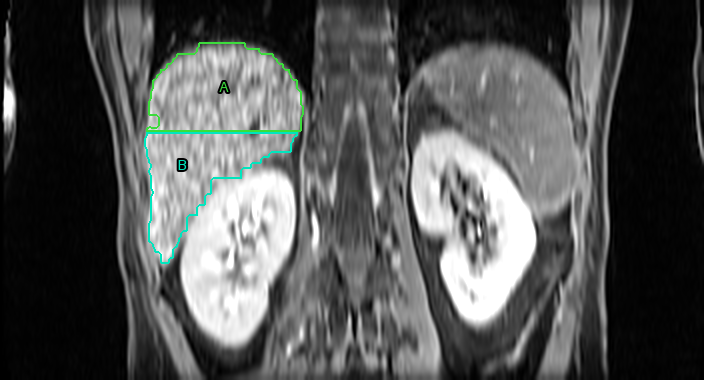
Gadoxetic acid (Gd-EOB-DTPA) enhanced liver MRI, hepatobiliary phase, coronal reformat, with regions outlined and lettered.
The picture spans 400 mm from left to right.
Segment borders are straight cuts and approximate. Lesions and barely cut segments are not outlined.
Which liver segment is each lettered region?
A: segment 7
B: segment 6